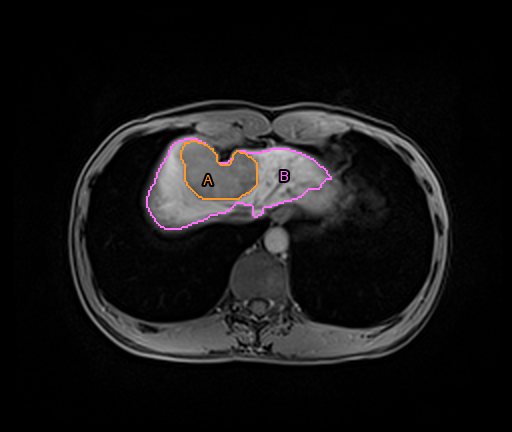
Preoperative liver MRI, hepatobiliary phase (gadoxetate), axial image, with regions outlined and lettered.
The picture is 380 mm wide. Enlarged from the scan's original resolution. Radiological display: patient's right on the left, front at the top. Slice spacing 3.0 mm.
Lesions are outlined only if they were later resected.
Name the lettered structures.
A: lesion (later resected)
B: liver